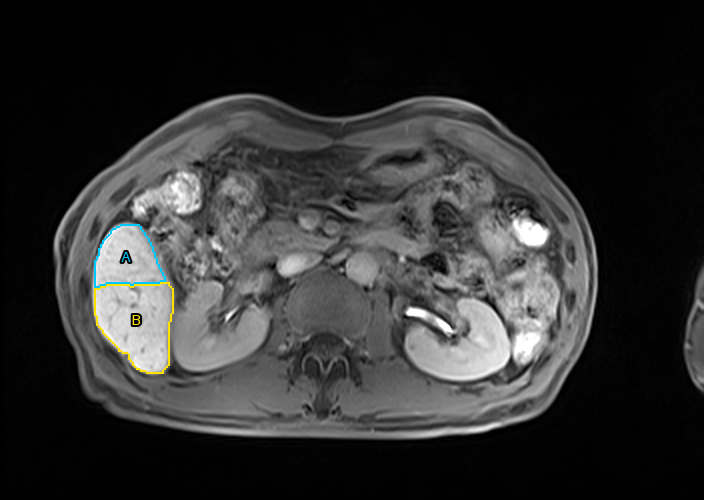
Gadoxetic acid (Gd-EOB-DTPA) enhanced liver MRI, hepatobiliary phase, axial slice, with lettered outlines.
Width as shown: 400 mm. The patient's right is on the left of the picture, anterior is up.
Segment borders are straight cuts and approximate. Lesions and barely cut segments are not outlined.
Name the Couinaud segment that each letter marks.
A: segment 5
B: segment 6